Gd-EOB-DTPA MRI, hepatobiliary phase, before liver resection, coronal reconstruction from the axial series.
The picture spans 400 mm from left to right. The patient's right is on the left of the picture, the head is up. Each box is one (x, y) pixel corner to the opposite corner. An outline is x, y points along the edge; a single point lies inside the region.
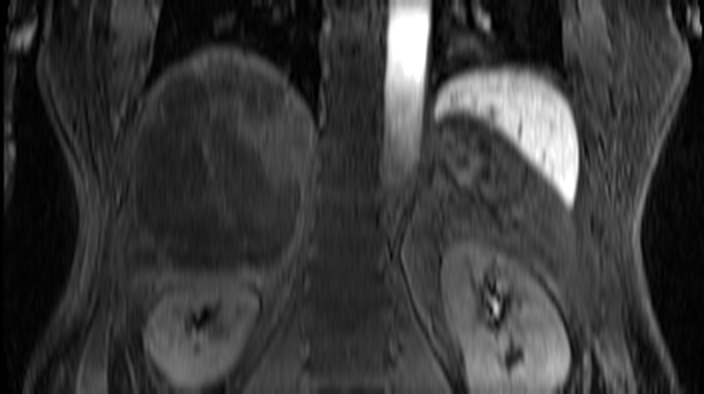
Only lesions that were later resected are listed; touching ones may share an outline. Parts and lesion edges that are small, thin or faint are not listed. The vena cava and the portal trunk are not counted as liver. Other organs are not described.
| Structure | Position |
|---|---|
| liver | outline 215,43 258,49 277,74 287,75 309,112 313,140 303,192 305,226 289,263 260,282 175,282 163,288 164,270 136,263 140,241 128,213 134,207 128,195 134,170 130,155 138,146 136,130 150,87 175,62 and outline 473,68 532,68 535,74 546,74 563,93 577,124 579,143 577,195 570,208 542,173 516,152 508,136 500,128 489,128 482,116 475,116 472,110 449,110 434,121 436,100 444,87 |
| spleen | outline 497,160 524,160 525,170 531,177 542,179 569,210 565,220 571,229 574,264 555,264 546,251 540,250 536,235 522,220 522,192 514,184 504,183 500,177 502,167 496,164 |
| focal liver lesion | outline 209,55 230,55 284,80 288,98 311,118 301,220 272,276 167,276 166,260 154,257 142,238 144,223 132,213 134,161 160,81; measuring 131 mm on this slice |